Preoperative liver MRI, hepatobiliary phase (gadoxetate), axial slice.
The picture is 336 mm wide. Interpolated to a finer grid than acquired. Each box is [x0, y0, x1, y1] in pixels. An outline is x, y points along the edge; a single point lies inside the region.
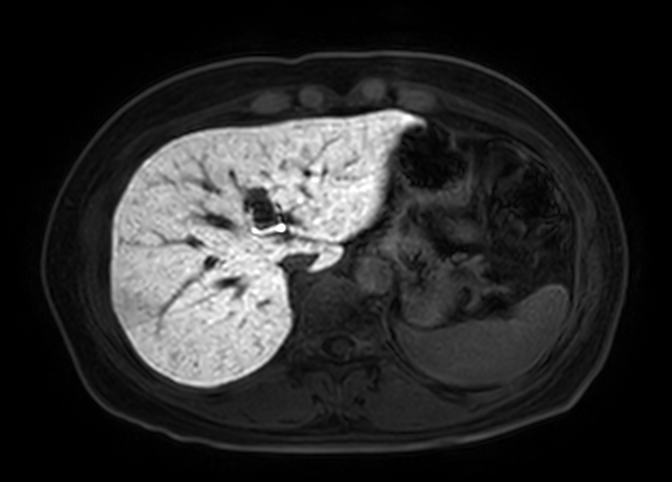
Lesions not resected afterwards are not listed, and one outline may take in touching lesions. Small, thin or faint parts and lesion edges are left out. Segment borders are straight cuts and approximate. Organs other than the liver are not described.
{"segment 1": "(326, 254)", "segment 3": "(329, 174)", "segment 4": "(211, 171)", "segment 7": "(204, 336)", "segment 8": "(159, 246)"}
This slice passes through no resected lesion.